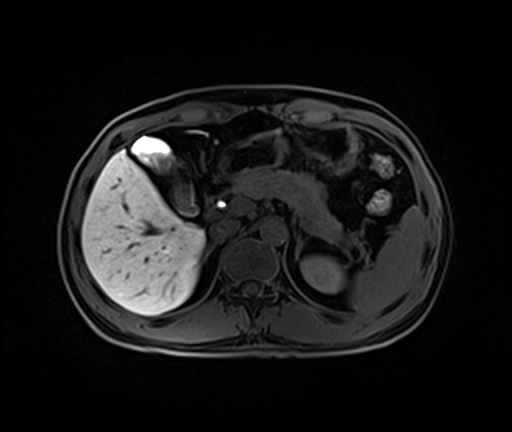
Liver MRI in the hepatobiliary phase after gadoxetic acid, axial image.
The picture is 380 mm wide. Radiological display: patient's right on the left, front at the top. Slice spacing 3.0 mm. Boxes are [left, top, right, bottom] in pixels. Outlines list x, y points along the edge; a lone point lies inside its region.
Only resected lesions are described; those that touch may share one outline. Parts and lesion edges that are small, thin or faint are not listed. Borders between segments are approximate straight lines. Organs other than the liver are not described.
{"S5": "(125, 201)", "S6": "(148, 275)"}